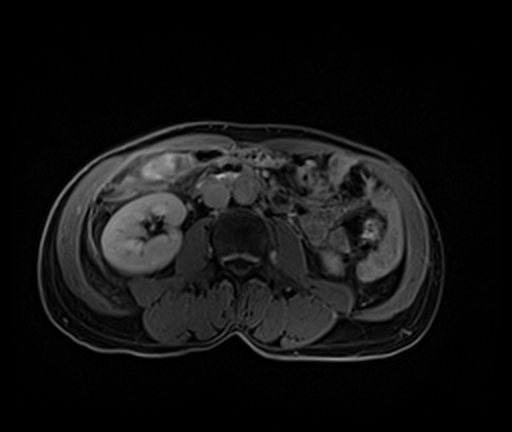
Gadoxetic acid (Gd-EOB-DTPA) enhanced liver MRI, hepatobiliary phase, transverse slice.
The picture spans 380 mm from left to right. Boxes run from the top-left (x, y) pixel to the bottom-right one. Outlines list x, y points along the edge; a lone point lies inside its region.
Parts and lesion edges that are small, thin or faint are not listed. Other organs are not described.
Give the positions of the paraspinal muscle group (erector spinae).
The right paraspinal muscle group (erector spinae) occupies (144, 280) to (233, 343). The left paraspinal muscle group (erector spinae) lies at (246, 290) to (337, 349).